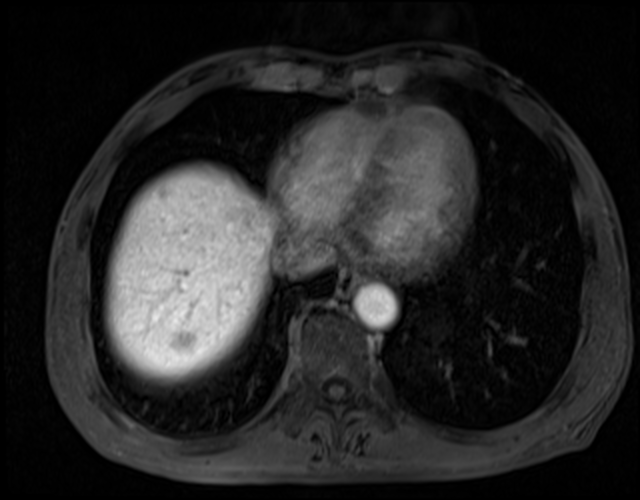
Preoperative liver MRI, hepatobiliary phase (gadoxetate), axial slice.
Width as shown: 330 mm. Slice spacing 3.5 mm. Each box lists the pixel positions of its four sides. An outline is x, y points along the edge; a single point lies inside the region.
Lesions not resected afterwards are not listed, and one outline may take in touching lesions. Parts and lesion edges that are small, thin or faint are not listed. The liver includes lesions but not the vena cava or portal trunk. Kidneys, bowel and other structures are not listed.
The liver is seen at left=104, top=162, right=277, bottom=379. The liver lesion occupies left=170, top=330, right=197, bottom=351, measuring 15 mm on this slice, hypointense to the surrounding liver.